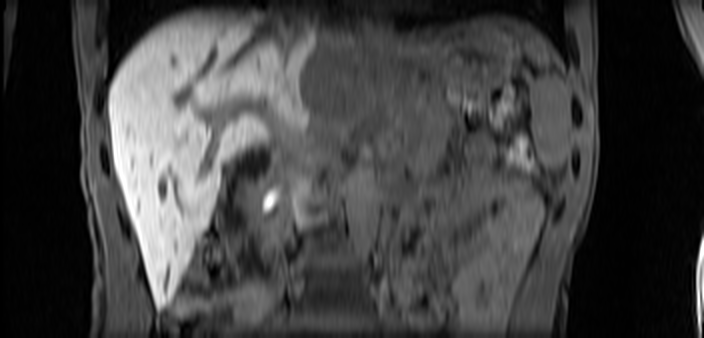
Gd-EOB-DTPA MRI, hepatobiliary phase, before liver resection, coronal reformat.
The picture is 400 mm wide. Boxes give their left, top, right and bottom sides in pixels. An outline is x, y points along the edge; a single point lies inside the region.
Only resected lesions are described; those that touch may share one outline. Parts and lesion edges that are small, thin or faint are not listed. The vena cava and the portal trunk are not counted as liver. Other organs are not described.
{"liver": "outline (203, 5) (258, 16) (261, 40) (277, 48) (281, 69) (301, 37) (346, 37) (416, 58) (419, 83) (392, 110) (367, 110) (369, 120) (311, 115) (308, 126) (263, 120) (269, 135) (253, 136) (223, 165) (207, 230) (169, 304) (157, 311) (114, 167) (110, 85) (155, 26)", "spleen": "outline (541, 74) (556, 79) (563, 91) (563, 151) (567, 157) (558, 168) (546, 167) (538, 151) (540, 143) (536, 141) (540, 133) (538, 122) (534, 120) (532, 85) (538, 83)", "focal liver lesion": "outline (319, 37) (346, 37) (349, 42) (376, 42) (379, 48) (399, 48) (411, 59) (409, 67) (415, 70) (413, 83) (392, 110) (388, 105) (373, 105) (364, 115) (307, 115) (298, 93) (300, 64) (306, 61) (306, 54) (318, 46); 68 mm across on this slice; darker than the surrounding parenchyma"}